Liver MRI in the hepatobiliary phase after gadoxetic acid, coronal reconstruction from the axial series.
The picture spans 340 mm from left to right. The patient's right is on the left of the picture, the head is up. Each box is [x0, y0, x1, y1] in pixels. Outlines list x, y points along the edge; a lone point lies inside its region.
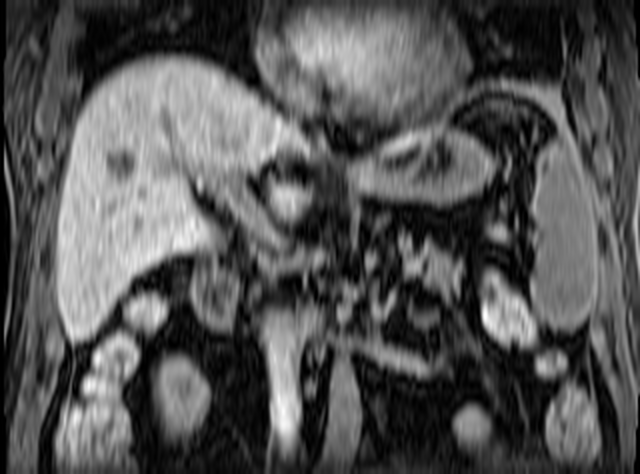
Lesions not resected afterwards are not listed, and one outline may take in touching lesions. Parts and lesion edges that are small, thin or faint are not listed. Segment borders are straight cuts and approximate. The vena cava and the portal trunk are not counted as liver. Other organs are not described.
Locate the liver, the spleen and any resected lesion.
The liver lies at outline 135,59 202,59 205,66 216,66 275,119 286,119 315,156 277,157 270,170 257,170 254,177 187,177 193,209 207,225 209,248 161,256 144,275 132,276 131,288 121,291 88,341 71,341 64,317 58,314 58,225 68,153 92,93 and box [270, 184, 313, 216] and point (410, 138). Spleen: [536, 138, 595, 328]. Lesion: [96, 145, 137, 183], in S8, longest diameter 25 mm here, darker than the surrounding parenchyma.